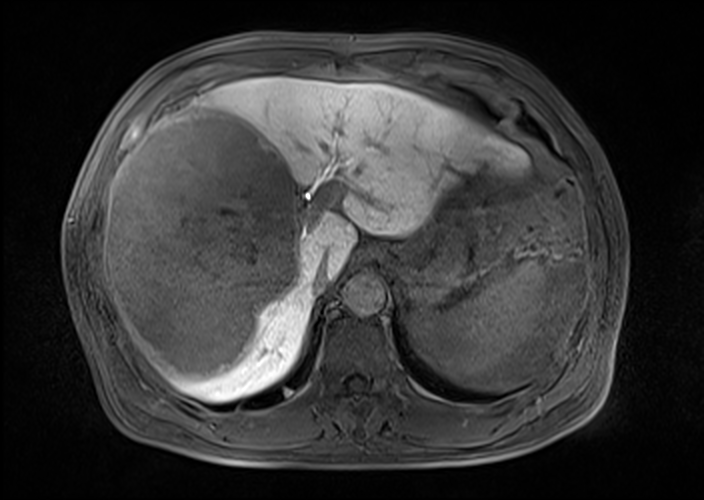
Preoperative liver MRI, hepatobiliary phase (gadoxetate), axial slice.
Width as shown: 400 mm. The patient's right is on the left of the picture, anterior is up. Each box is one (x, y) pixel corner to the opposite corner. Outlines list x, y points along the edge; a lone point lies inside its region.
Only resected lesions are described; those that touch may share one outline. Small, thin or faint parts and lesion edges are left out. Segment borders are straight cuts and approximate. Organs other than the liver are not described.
Segment I occupies outline 326,212 343,216 353,224 357,232 357,239 345,263 333,277 328,275 325,259 320,259 317,263 310,259 310,252 304,243 306,236. Segment II: outline 348,84 381,84 453,110 523,152 525,165 519,169 497,165 480,165 469,171 462,169 439,192 419,225 397,235 370,233 348,221 344,215 348,184 342,179 340,160 348,137. Segment IV lies at outline 260,78 297,78 347,86 347,137 343,155 331,175 319,183 308,183 305,191 298,185 240,85 240,82. Segment VII lies at outline 312,274 311,309 299,349 285,373 271,383 229,399 208,401 184,393 158,367 164,360. Segment VIII is seen at outline 234,84 241,86 303,192 301,241 315,264 315,271 156,365 138,343 116,297 114,270 110,263 112,190 116,174 124,158 138,147 142,136 156,122 206,92. Liver lesion: outline 186,106 219,108 259,124 293,166 301,194 297,273 265,300 249,353 215,375 182,371 158,355 118,305 114,285 110,230 126,162 158,122, located in segment VIII, 154 mm across on this slice, hypointense to the surrounding liver.